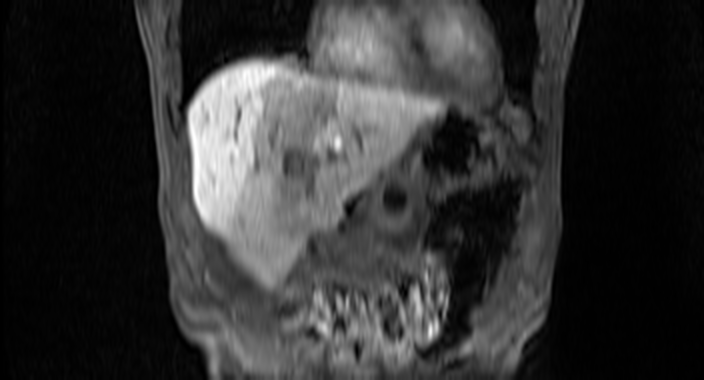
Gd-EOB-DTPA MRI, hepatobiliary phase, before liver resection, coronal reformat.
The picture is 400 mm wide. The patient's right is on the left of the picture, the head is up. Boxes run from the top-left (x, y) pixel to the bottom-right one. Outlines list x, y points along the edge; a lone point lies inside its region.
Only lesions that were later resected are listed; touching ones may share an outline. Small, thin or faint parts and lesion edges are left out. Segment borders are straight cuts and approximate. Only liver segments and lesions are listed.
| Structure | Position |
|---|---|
| segment II | (320, 84) to (443, 142) |
| segment III | outline 320,143 409,143 395,162 383,170 376,184 357,189 351,199 345,201 338,231 321,231 316,225 326,207 312,175 304,172 314,162 |
| segment IV | outline 257,58 326,79 335,91 319,151 303,170 325,209 278,284 257,284 260,275 224,241 232,217 222,175 278,88 278,75 263,73 266,64 |
| segment V | outline 192,148 237,148 221,175 229,191 227,215 231,217 223,241 202,225 194,204 |
| segment VIII | outline 227,63 264,63 263,74 277,75 275,93 269,94 265,104 259,106 259,114 249,122 245,141 238,147 191,147 186,130 190,101 196,98 204,80 210,79 218,69 224,69 |
| hepatic lesion | (280, 143) to (313, 178); located in segment IV; measuring 23 mm on this slice; hypointense relative to the liver |